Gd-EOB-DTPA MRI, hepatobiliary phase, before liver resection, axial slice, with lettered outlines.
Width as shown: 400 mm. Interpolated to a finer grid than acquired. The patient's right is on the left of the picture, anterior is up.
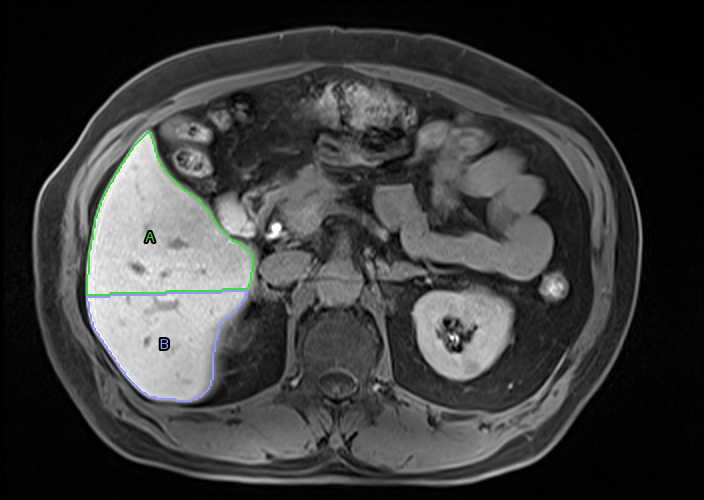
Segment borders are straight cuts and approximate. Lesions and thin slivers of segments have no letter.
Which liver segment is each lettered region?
A: S5
B: S6